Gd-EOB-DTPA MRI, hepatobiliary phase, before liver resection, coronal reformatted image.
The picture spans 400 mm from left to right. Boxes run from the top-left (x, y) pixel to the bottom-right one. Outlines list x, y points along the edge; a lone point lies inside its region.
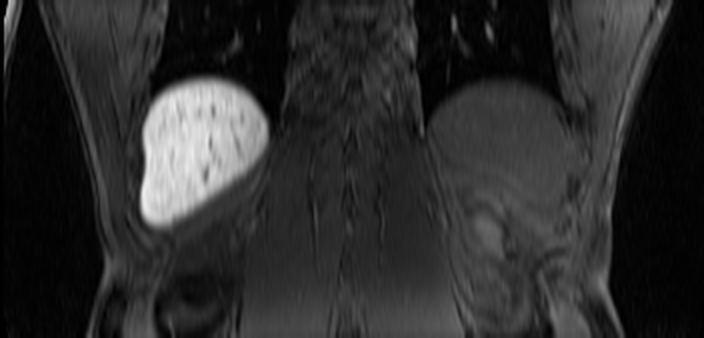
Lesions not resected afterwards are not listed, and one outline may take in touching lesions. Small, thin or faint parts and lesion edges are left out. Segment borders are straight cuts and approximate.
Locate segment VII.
(142, 79) to (267, 168).
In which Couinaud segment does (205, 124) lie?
Segment VII.
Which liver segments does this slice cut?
Segments VI and VII.
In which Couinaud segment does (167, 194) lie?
Segment VI.